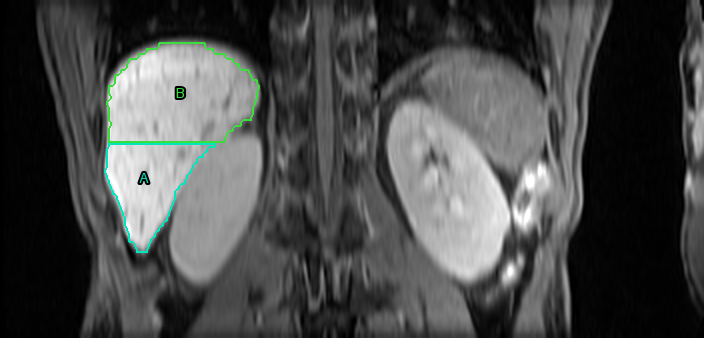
Hepatobiliary-phase MRI of the liver with Gd-EOB-DTPA, coronal reformat, with lettered outlines.
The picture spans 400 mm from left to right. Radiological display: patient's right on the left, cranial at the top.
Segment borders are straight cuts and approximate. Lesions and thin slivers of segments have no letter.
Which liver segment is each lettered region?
A: segment VI
B: segment VII